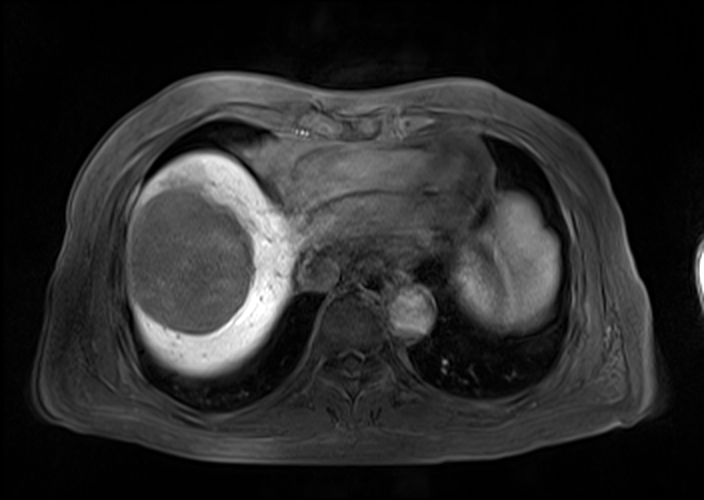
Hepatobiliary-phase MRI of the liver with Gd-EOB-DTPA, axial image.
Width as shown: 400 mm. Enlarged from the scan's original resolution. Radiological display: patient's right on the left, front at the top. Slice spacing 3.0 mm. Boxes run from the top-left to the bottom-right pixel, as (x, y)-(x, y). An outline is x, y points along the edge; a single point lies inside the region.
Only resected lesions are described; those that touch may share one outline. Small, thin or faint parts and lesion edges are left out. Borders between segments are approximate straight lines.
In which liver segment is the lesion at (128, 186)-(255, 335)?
S8, partly also S7.
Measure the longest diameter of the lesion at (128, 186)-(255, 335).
About 89 mm.
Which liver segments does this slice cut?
S4, S7 and S8.
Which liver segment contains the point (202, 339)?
S7.
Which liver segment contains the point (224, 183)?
S4.
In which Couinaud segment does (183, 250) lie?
S8.
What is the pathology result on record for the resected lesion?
Hepatocellular carcinoma.